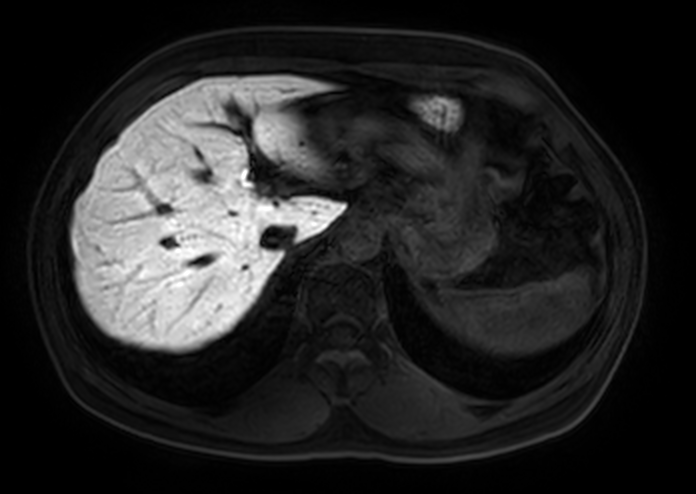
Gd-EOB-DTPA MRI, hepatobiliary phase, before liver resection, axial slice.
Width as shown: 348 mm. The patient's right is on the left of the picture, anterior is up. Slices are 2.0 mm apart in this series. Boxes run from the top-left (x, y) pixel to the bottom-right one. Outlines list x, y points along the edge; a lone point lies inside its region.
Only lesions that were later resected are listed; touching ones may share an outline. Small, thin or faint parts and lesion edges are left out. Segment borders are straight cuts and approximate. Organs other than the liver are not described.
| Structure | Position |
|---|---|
| segment I (caudate lobe) | outline 292,198 321,198 347,205 317,237 298,243 297,225 270,225 262,229 262,200 273,204 |
| segment III (left lateral section, inferior) | outline 272,74 313,78 339,88 304,95 305,99 279,108 280,112 303,112 307,120 303,137 333,164 331,171 315,177 298,175 281,161 268,157 256,143 252,118 240,109 232,76 |
| segment IV (left medial section) | outline 202,78 233,80 241,111 233,103 225,104 225,109 235,116 235,123 229,127 247,146 247,181 261,199 166,101 168,96 |
| segment VII (right posterior section, superior) | outline 256,244 285,255 263,284 251,311 203,345 152,347 136,343 100,327 80,299 92,292 |
| segment VIII (right anterior section, superior) | outline 164,100 261,200 261,243 80,295 74,279 76,254 70,243 72,212 94,179 100,156 114,147 122,132 148,106 |
This slice passes through no resected lesion.